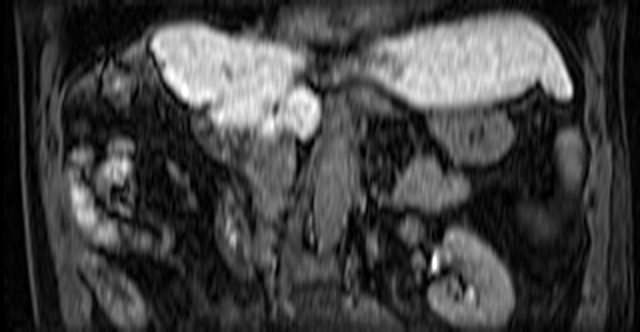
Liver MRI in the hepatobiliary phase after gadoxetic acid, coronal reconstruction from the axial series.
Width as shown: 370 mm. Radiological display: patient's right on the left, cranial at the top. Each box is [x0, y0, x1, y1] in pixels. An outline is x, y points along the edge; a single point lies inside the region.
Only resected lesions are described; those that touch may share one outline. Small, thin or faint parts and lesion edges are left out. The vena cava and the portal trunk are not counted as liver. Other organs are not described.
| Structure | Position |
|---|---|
| liver | [152, 21, 319, 139] and [372, 16, 571, 103] |